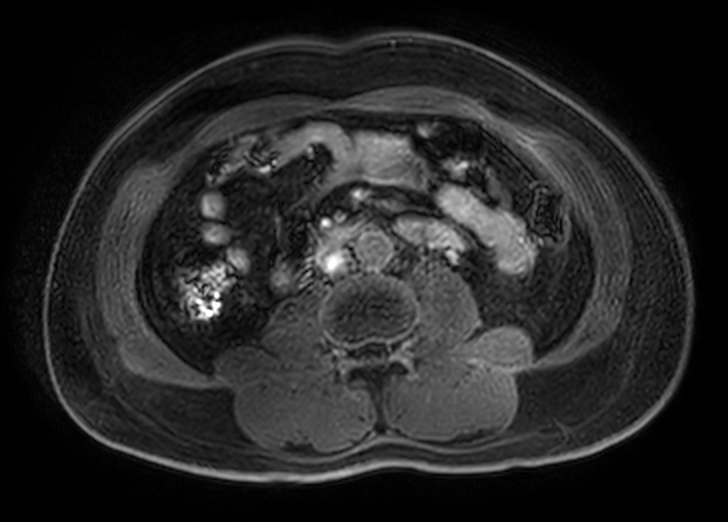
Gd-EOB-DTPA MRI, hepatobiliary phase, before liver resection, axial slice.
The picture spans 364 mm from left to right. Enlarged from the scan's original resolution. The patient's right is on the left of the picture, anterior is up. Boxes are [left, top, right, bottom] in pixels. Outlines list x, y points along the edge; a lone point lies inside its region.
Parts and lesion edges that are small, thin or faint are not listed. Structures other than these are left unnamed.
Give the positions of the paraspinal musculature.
The right paraspinal musculature occupies [236, 380, 367, 451]. The left paraspinal musculature is seen at [388, 358, 517, 439].